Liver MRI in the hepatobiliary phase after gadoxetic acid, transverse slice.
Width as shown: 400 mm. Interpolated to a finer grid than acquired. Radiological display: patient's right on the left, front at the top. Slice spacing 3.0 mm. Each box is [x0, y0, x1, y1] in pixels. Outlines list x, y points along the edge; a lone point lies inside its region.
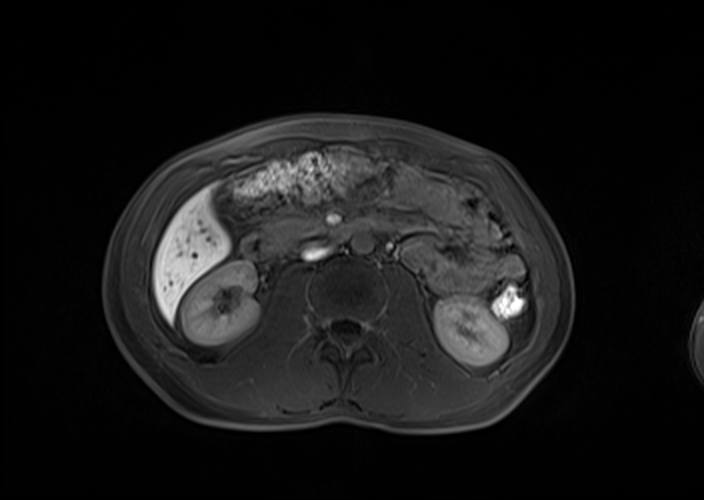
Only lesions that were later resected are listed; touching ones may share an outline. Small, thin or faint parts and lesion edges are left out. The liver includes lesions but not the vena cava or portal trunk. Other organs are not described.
Liver: outline 212,182 221,182 211,192 211,209 221,224 219,227 229,236 229,255 208,267 187,288 175,308 173,327 170,327 154,297 152,264 174,214 200,188. Right paraspinal musculature: outline 310,338 315,359 331,362 337,374 337,393 324,399 315,409 256,409 234,405 214,397 194,377 194,368 200,364 295,354. The left paraspinal musculature lies at (395, 387).
This slice passes through no resected lesion.